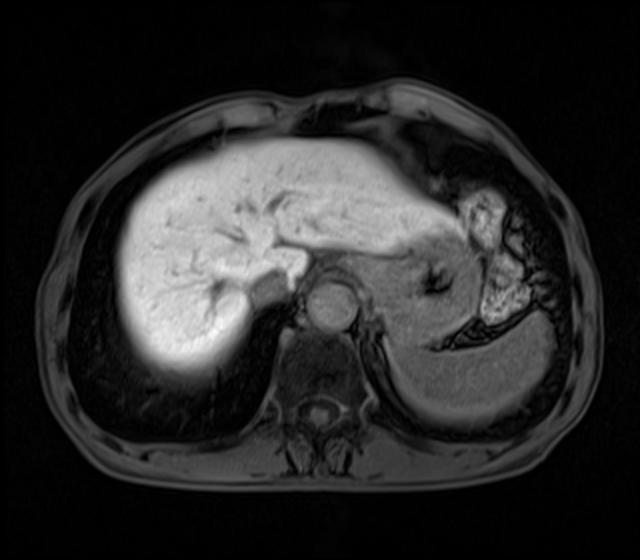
Liver MRI in the hepatobiliary phase after gadoxetic acid, axial slice.
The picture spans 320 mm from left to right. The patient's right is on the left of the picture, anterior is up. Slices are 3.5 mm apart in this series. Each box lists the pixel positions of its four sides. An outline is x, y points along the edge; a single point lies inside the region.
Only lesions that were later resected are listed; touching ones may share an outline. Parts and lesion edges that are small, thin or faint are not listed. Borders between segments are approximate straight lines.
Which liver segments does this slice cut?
Segments I, II, IV, VII and VIII.
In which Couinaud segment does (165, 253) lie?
Segment VIII (right anterior section, superior).